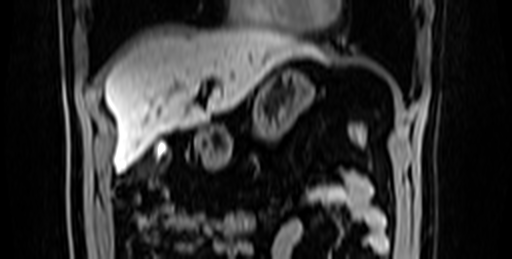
Gadoxetic acid (Gd-EOB-DTPA) enhanced liver MRI, hepatobiliary phase, coronal reconstruction from the axial series.
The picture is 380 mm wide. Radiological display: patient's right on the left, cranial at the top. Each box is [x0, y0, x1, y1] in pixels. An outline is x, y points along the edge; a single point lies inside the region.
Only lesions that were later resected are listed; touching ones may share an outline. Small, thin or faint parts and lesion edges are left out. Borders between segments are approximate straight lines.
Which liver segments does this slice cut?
Segments 2, 3, 4, 5 and 8.
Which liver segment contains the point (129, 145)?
Segment 5.
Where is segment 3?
[208, 81, 257, 112].